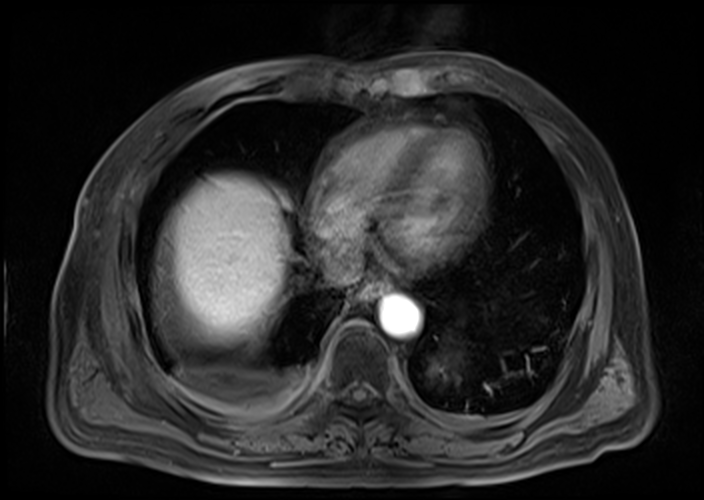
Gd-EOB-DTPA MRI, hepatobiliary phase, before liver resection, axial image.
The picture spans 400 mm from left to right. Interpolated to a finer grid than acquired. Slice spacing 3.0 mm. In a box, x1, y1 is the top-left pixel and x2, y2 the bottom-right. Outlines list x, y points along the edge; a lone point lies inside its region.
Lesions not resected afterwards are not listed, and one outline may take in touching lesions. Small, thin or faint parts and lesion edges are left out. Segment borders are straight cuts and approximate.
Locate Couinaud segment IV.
Outline 226,178 249,180 263,188 275,204 279,227 202,187.
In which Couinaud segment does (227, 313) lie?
Couinaud segment VII.
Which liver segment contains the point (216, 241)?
Couinaud segment VIII.
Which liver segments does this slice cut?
Couinaud segments IV, VII and VIII.